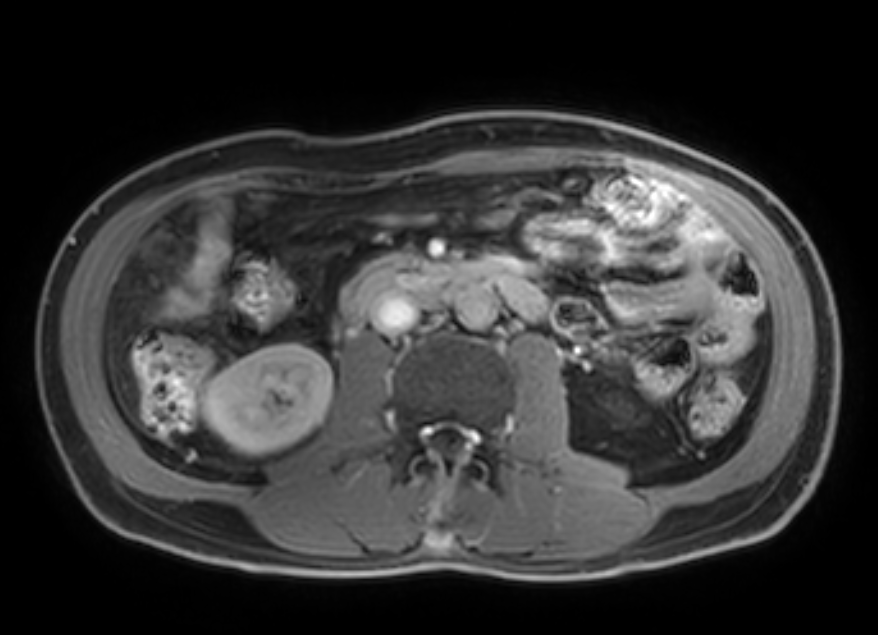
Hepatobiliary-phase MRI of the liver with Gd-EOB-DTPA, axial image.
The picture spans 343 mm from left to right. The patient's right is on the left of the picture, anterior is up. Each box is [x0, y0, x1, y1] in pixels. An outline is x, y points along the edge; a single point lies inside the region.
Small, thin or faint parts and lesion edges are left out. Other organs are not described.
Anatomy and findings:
- Right paraspinal muscle group: [253, 454, 430, 555]
- Left paraspinal muscle group: [445, 467, 646, 557]